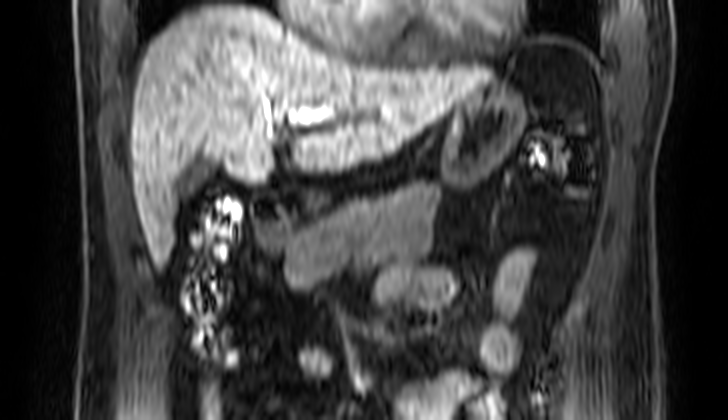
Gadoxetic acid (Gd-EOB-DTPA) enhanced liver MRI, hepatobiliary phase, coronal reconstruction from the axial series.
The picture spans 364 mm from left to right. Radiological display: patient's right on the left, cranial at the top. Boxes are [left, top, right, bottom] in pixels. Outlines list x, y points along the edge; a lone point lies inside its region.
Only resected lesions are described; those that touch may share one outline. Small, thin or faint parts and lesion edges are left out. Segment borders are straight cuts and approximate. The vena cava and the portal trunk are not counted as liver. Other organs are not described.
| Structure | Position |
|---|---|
| liver | outline 209,4 258,8 327,60 371,68 478,64 487,69 487,78 392,151 348,167 303,167 296,149 316,125 307,112 275,115 270,108 263,130 271,158 263,178 233,175 220,155 187,163 173,181 171,250 164,263 155,263 134,190 134,97 152,41 185,12 |